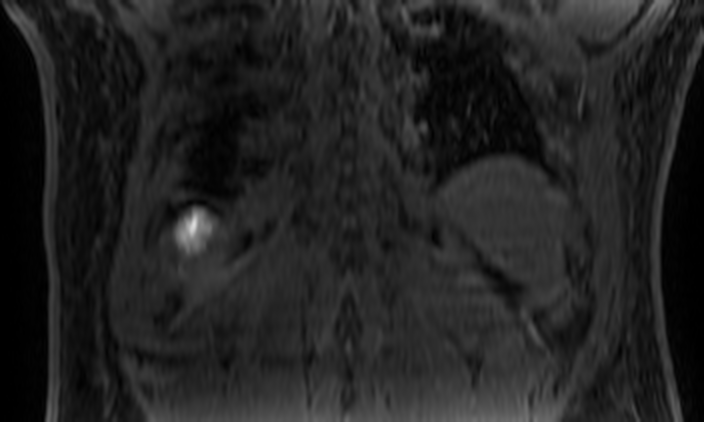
Gadoxetic acid (Gd-EOB-DTPA) enhanced liver MRI, hepatobiliary phase, coronal reconstruction from the axial series.
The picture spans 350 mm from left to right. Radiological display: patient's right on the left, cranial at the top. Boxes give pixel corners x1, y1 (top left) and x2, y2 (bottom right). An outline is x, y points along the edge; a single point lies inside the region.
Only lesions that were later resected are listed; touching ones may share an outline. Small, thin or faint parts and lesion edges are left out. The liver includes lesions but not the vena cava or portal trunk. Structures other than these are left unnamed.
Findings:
- Spleen: x1=454 y1=165 x2=555 y2=288